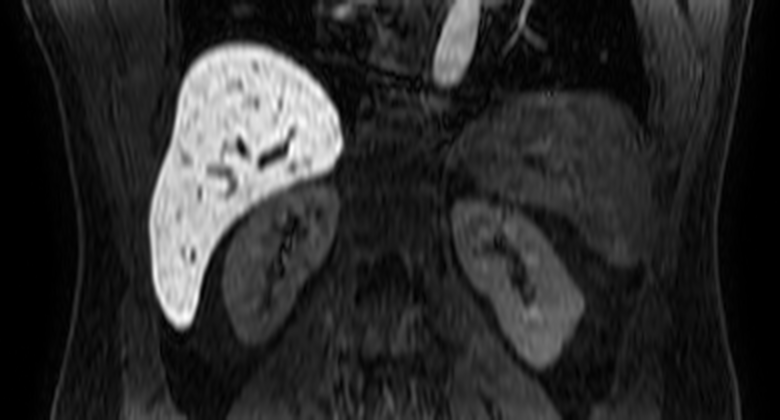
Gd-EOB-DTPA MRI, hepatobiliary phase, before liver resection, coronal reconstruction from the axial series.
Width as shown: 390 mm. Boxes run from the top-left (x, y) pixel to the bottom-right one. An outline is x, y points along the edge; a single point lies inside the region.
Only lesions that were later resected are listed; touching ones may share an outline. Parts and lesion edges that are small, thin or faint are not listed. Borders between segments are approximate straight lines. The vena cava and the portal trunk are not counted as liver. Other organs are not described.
Findings:
- Liver: outline 219,44 254,44 286,56 302,68 303,74 321,89 341,125 341,154 328,175 287,183 274,191 261,191 261,198 249,203 247,210 235,217 225,229 199,285 195,314 187,330 177,331 170,326 152,290 156,285 150,270 150,205 172,130 176,89 196,57
- Spleen: outline 469,140 478,140 485,148 502,148 505,152 512,152 521,164 543,181 543,190 532,199 523,199 520,195 503,195 494,187 487,187 484,177 474,170 466,158 and outline 535,92 592,92 627,117 649,177 655,230 648,247 635,247 628,259 596,250 580,213 564,206 582,186 580,169 529,147 538,137 510,122 510,109
No lesion that was later resected is cut by this slice.